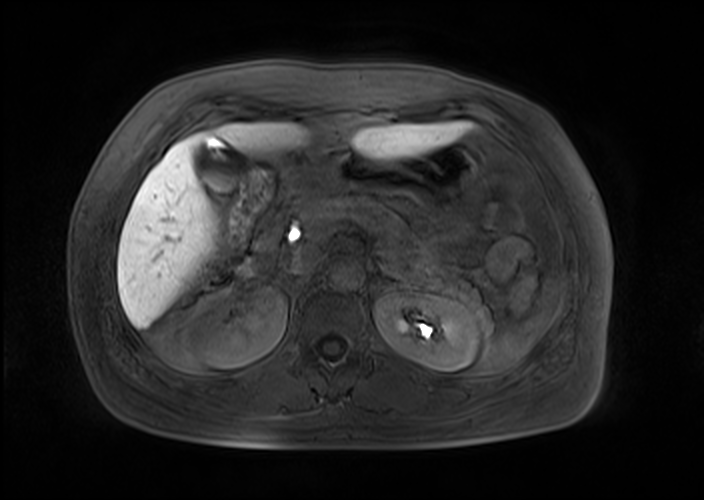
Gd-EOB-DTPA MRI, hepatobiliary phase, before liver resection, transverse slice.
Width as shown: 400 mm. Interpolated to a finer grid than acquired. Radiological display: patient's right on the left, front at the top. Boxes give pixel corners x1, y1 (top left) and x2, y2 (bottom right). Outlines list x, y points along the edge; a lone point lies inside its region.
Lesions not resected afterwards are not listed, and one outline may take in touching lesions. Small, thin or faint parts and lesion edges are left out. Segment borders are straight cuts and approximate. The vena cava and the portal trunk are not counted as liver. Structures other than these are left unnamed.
Liver: x1=116 y1=136 x2=213 y2=369 and x1=218 y1=124 x2=301 y2=149 and x1=350 y1=122 x2=471 y2=159. The right paraspinal muscle group (erector spinae) is seen at (266, 393). The left paraspinal muscle group (erector spinae) lies at (388, 389). Liver lesion: outline 184,308 187,308 187,311 183,318 183,335 187,347 199,358 197,365 191,369 183,365 172,365 160,350 144,337 146,328 153,328 156,322 169,318, located in Couinaud segment VI, longest diameter 36 mm here, darker than the surrounding parenchyma.